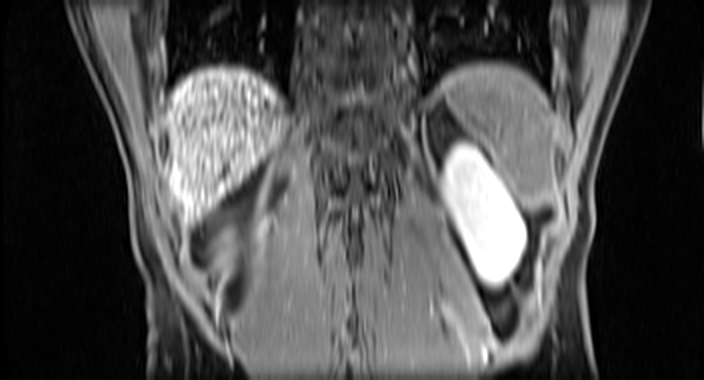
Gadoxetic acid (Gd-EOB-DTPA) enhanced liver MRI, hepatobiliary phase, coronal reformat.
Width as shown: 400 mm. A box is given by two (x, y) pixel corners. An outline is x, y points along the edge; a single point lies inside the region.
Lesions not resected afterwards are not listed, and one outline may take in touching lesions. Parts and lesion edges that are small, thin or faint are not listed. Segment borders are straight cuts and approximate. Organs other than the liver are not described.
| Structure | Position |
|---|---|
| segment VI | outline (169, 132) (275, 132) (275, 146) (268, 152) (257, 152) (253, 167) (245, 168) (241, 178) (223, 178) (219, 193) (213, 196) (213, 204) (205, 207) (203, 215) (190, 215) (170, 193) (174, 149) |
| segment VII | outline (196, 69) (247, 69) (255, 79) (268, 79) (269, 88) (275, 91) (275, 104) (281, 106) (281, 130) (170, 131) (170, 101) (174, 91) (180, 88) (180, 80) (190, 79) |
No resected lesion lies on this slice.